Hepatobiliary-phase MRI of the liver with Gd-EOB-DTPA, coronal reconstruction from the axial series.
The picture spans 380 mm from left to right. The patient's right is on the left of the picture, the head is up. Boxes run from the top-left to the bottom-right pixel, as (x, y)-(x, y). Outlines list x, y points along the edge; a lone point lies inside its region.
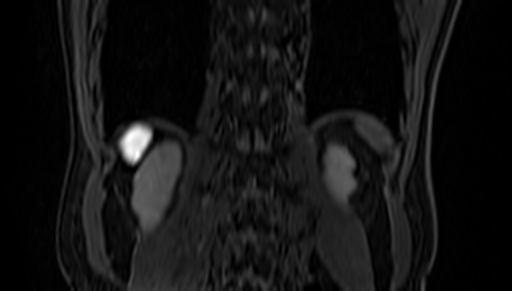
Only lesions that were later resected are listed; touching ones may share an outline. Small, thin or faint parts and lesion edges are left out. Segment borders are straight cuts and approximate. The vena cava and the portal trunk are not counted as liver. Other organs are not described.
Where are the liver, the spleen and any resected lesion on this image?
The liver lies at outline (135, 125) (140, 125) (142, 129) (149, 130) (149, 140) (145, 148) (141, 150) (137, 160) (129, 161) (122, 148) (122, 142) (126, 134). Spleen: outline (361, 121) (376, 121) (377, 122) (377, 128) (375, 128) (373, 132) (379, 134) (379, 140) (370, 140) (368, 136) (362, 136) (360, 132).
No lesion that was later resected is cut by this slice.